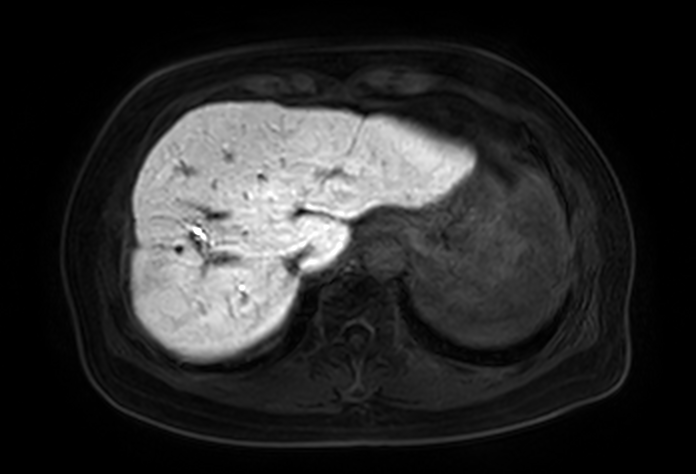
Preoperative liver MRI, hepatobiliary phase (gadoxetate), axial image.
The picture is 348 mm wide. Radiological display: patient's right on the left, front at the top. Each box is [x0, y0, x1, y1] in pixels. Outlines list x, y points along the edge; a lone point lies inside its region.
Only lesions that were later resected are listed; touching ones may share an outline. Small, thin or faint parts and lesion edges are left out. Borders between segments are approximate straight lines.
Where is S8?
Outline 140,176 287,224 297,249 287,257 136,255 140,240 134,223 134,190.
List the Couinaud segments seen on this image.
S1, S2, S4, S7 and S8.
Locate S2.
[300, 110, 473, 221].
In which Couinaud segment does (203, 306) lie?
S7.
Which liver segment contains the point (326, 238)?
S1.